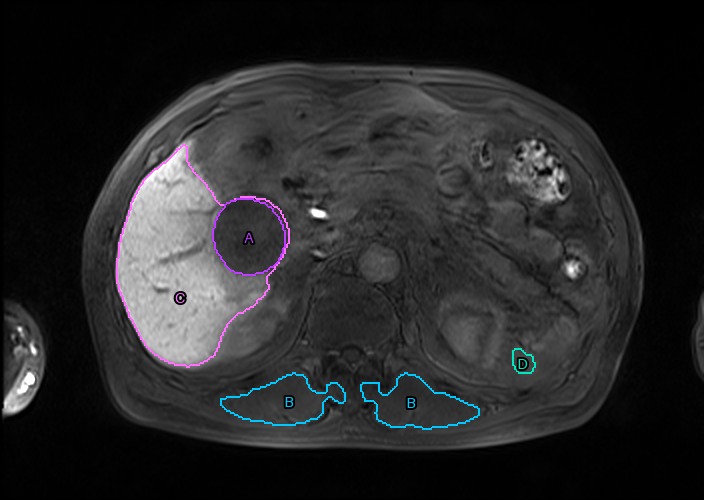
Liver MRI in the hepatobiliary phase after gadoxetic acid, axial image, with lettered outlines.
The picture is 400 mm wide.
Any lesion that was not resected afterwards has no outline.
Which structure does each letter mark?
A: lesion (later resected)
B: back muscle group (paraspinal)
C: liver
D: spleen